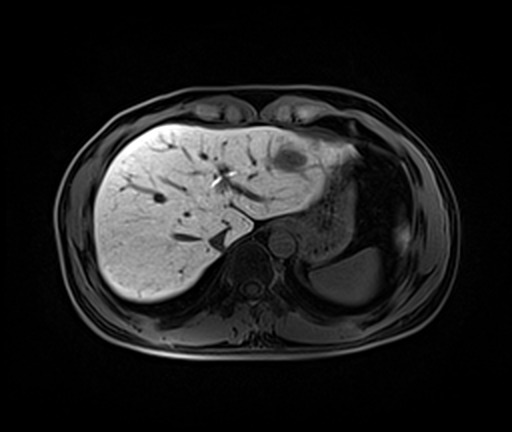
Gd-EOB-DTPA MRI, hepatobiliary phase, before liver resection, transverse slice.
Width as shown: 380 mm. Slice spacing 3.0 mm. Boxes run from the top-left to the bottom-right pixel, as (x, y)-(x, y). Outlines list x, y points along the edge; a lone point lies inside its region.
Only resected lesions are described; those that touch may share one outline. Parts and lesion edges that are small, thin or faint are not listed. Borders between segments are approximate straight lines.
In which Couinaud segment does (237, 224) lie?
Segment I.
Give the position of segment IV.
Outline (172, 122) (219, 128) (227, 196) (225, 213) (130, 145) (130, 142) (142, 134).
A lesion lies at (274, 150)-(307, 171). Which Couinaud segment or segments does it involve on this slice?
Segment II.
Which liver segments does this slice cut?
Segments I, II, IV, VII and VIII.
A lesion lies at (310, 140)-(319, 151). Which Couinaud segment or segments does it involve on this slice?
Segment II.
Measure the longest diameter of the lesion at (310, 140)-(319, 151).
About 9 mm.